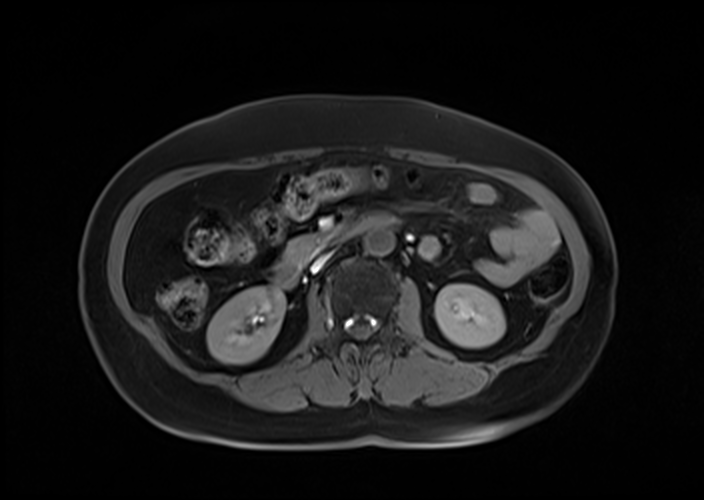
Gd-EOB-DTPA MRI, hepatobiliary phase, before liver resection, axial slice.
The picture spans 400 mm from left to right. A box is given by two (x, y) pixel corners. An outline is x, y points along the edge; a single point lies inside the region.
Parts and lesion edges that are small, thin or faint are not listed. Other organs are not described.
{"right paraspinal muscle group": "outline (304, 356) (314, 360) (351, 362) (355, 370) (355, 391) (347, 407) (326, 407) (312, 399) (305, 404) (305, 409) (280, 411) (258, 405) (246, 395) (248, 380) (299, 364)", "left paraspinal muscle group": "outline (412, 350) (432, 364) (479, 374) (483, 378) (481, 389) (463, 399) (431, 405) (427, 397) (420, 397) (411, 405) (382, 403) (370, 377) (372, 364) (382, 356) (392, 360) (398, 356) (409, 358)"}